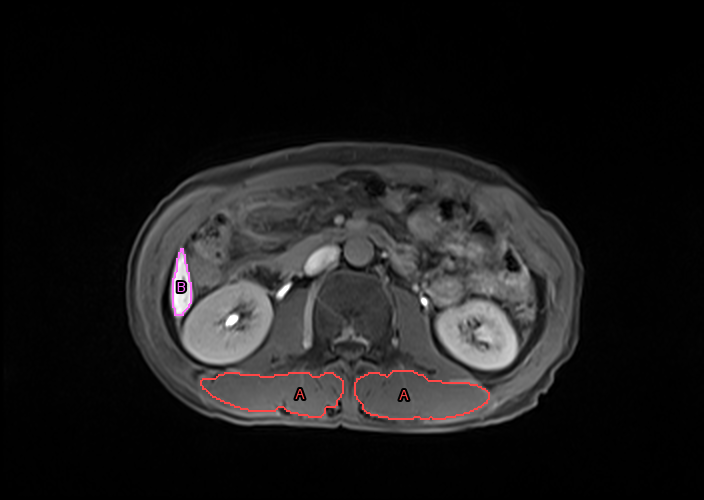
Liver MRI in the hepatobiliary phase after gadoxetic acid, axial image, with regions outlined and lettered.
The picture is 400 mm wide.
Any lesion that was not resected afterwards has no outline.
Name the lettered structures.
A: paraspinal musculature
B: liver